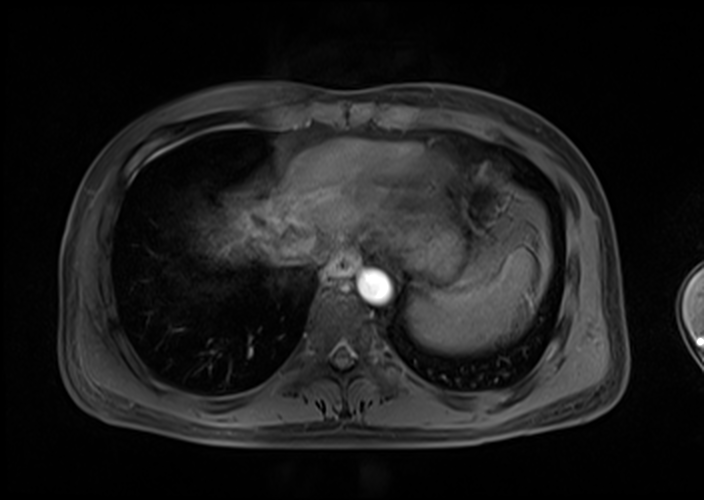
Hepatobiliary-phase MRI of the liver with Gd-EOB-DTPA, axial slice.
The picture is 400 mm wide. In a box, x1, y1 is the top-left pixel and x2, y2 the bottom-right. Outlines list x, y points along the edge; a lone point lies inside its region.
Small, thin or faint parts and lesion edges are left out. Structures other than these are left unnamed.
Located structures:
- Spleen: outline 516,252 529,252 531,275 511,329 467,345 444,345 426,337 418,325 418,308 449,308 481,296 496,287